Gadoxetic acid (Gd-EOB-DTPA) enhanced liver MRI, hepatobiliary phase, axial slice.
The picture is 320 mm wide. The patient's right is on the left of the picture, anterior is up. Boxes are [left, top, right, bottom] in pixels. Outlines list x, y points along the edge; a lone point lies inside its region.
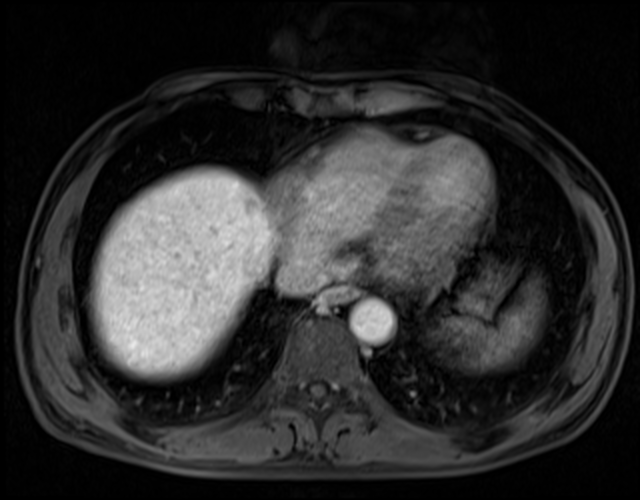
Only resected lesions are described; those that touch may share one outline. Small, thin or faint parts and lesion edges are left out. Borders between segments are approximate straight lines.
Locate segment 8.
Outline 130,198 269,264 267,275 254,281 249,291 239,297 90,299 98,242 112,214.
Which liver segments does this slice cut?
Segments 4, 7 and 8.
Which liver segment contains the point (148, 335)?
Segment 7.